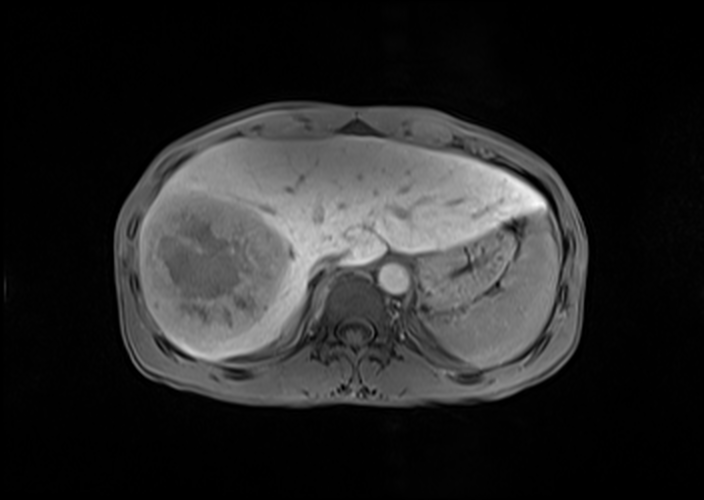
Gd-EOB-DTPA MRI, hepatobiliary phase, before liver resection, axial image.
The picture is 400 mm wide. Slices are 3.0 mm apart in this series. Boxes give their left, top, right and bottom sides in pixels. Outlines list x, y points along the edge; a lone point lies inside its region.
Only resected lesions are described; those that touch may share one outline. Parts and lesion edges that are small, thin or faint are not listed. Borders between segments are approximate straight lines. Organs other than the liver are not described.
Segment I lies at outline (356, 228) (363, 228) (373, 232) (385, 246) (383, 255) (369, 265) (336, 267) (334, 262) (340, 257) (336, 251) (336, 246) (340, 238). Segment II: outline (400, 140) (463, 154) (484, 166) (507, 170) (537, 188) (547, 207) (541, 213) (532, 211) (500, 225) (497, 233) (465, 243) (419, 253) (398, 251) (358, 224). Segment IV is seen at outline (270, 134) (307, 134) (310, 138) (371, 134) (391, 136) (399, 143) (357, 227) (340, 235) (234, 139). Segment VII is seen at outline (164, 184) (230, 216) (247, 220) (272, 238) (315, 258) (301, 307) (263, 347) (241, 355) (202, 359) (178, 347) (160, 331) (140, 291) (140, 234) (142, 222). Segment VIII: outline (232, 138) (341, 236) (333, 253) (316, 259) (272, 237) (259, 225) (230, 215) (166, 183) (192, 158). The lesion lies at outline (180, 194) (213, 194) (241, 200) (257, 210) (287, 244) (287, 265) (277, 293) (255, 319) (230, 331) (229, 335) (202, 339) (197, 333) (172, 325) (156, 311) (142, 289) (144, 242) (150, 220) (164, 198), located in segment VII, measuring 86 mm on this slice, hypointense to the surrounding liver.